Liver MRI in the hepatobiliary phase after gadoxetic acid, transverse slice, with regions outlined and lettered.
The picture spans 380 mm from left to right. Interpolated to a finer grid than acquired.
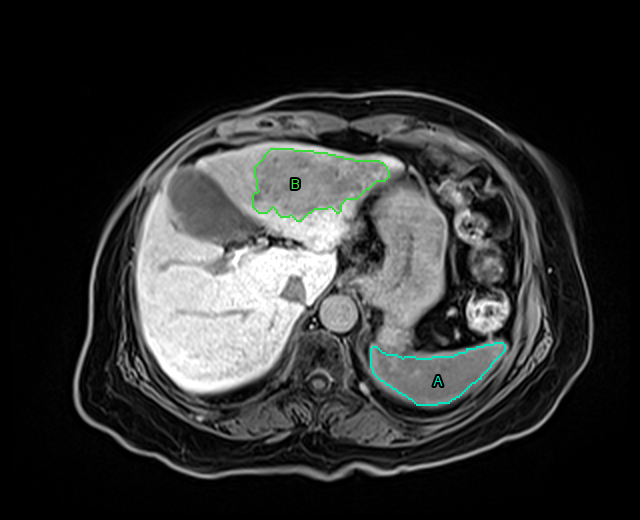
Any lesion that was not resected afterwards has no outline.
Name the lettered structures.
A: spleen
B: lesion (later resected)